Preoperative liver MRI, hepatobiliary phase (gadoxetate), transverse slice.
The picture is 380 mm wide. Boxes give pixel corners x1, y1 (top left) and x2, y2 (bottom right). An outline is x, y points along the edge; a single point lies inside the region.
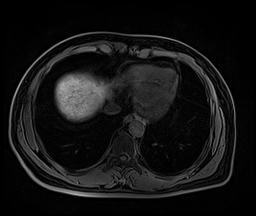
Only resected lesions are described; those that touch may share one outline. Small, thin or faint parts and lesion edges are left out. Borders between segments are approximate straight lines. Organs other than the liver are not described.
S4 lies at outline 73,74 86,74 92,78 102,82 106,87 106,93 102,101 99,103 58,83 66,76. S7 occupies outline 90,114 91,114 89,116 85,117 82,119 73,119 72,118 70,118 75,118 76,117 80,117 81,116 84,116 85,115 89,115. S8 is seen at outline 58,84 98,103 99,105 92,113 75,117 68,117 61,111 57,103 56,88.